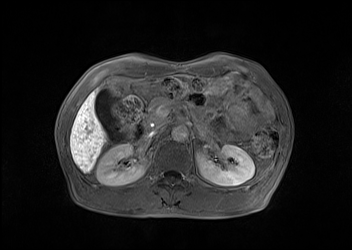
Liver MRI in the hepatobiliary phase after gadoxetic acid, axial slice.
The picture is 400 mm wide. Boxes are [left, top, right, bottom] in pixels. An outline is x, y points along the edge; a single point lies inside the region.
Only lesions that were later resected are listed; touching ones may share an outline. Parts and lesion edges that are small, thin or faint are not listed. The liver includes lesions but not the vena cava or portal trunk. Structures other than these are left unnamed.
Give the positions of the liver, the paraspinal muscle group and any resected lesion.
The liver lies at [70, 91, 106, 172]. The right paraspinal muscle group lies at (143, 198). The left paraspinal muscle group lies at (196, 199).
No lesion that was later resected is cut by this slice.